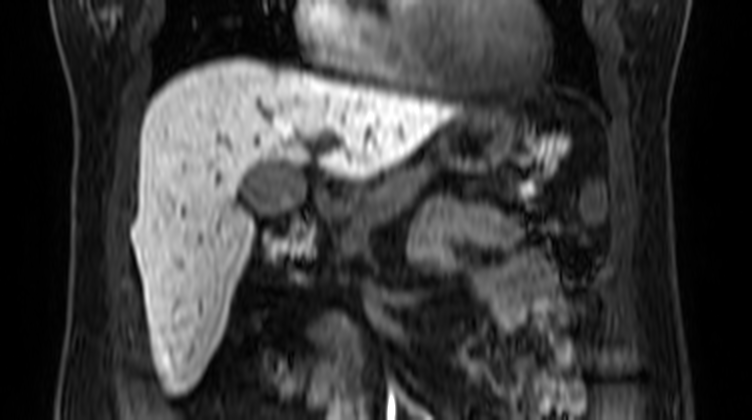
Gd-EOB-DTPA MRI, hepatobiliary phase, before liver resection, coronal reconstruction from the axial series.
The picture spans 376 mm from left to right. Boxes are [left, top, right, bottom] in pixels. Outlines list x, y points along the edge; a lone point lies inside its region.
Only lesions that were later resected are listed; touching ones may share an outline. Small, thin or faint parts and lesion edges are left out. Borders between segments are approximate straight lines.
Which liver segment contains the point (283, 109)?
S4.
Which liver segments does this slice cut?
S2, S3, S4, S5 and S8.
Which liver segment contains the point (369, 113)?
S2.
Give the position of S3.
[320, 140, 419, 179].
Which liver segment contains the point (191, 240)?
S5.
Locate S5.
[132, 172, 253, 391].